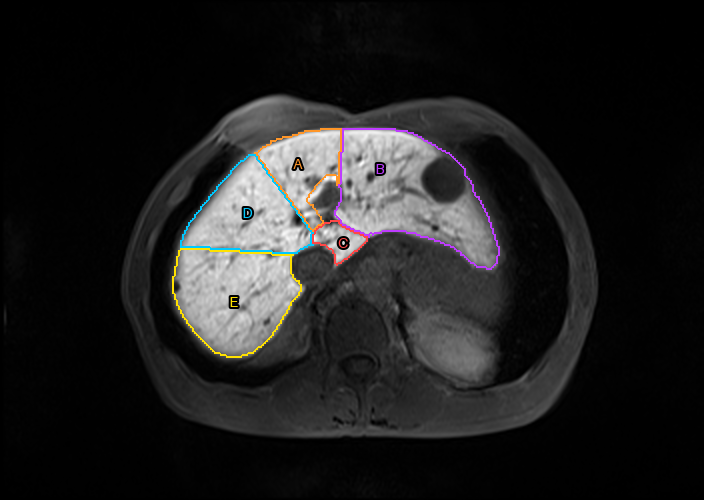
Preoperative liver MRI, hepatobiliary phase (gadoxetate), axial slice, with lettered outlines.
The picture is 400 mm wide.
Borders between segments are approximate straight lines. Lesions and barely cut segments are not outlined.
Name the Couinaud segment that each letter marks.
A: segment IV (left medial section)
B: segment II (left lateral section, superior)
C: segment I (caudate lobe)
D: segment VIII (right anterior section, superior)
E: segment VII (right posterior section, superior)